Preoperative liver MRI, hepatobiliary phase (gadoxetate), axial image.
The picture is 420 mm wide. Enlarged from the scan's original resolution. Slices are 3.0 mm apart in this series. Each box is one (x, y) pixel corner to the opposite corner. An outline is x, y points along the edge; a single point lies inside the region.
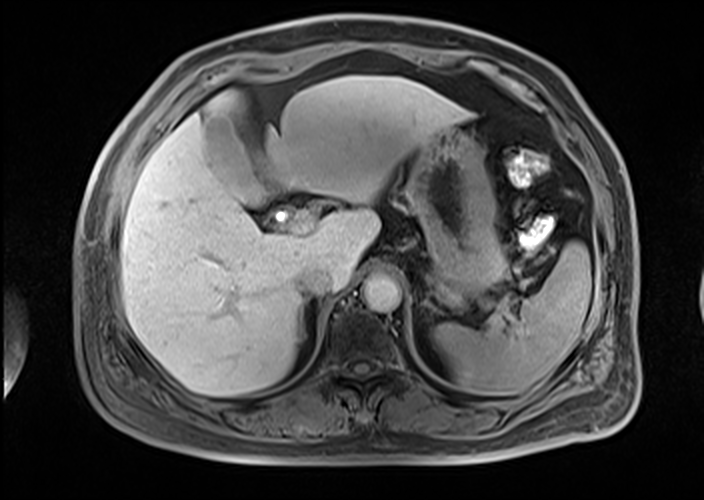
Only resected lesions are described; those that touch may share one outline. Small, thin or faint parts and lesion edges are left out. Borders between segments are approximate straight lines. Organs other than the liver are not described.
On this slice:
- S1: outline 358,208 379,216 379,231 359,254 347,285 334,291 334,282 323,267 302,261 298,240 315,232 330,212
- S3: outline 344,76 403,76 406,80 427,86 468,112 477,112 477,117 440,129 406,153 391,168 385,185 367,203 350,203 331,193 274,189 266,179 268,124 279,136 282,112 298,92
- S4: outline 224,90 239,90 237,109 235,111 233,109 220,109 215,113 210,113 209,119 206,121 206,118 202,115 204,106 210,100 213,100 218,94 221,94
- S5: outline 194,112 201,112 205,118 203,157 221,183 262,232 299,238 301,263 291,279 124,295 120,246 128,204 150,161 150,154
- S6: outline 276,280 291,280 297,300 287,367 271,383 235,395 212,395 192,391 184,385 138,339 124,311 124,296 132,294
This slice passes through no resected lesion.